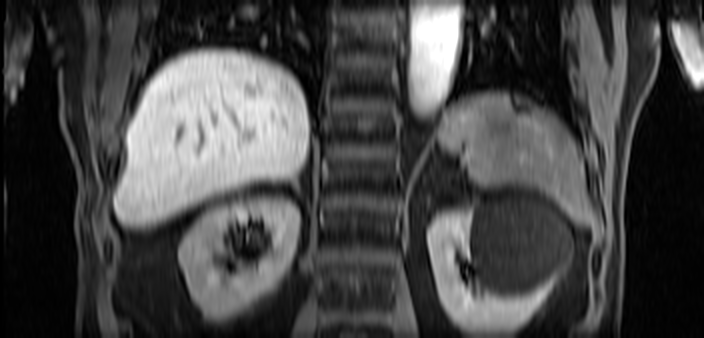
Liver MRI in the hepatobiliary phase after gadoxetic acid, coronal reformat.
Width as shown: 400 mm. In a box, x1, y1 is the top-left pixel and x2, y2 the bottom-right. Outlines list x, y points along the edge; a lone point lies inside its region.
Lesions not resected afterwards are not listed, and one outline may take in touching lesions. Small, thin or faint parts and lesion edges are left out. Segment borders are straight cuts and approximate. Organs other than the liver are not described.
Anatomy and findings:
- Couinaud segment V: (143, 147)
- Couinaud segment VI: (203, 164)
- Couinaud segment VII: (202, 92)
- Couinaud segment VIII: (142, 121)